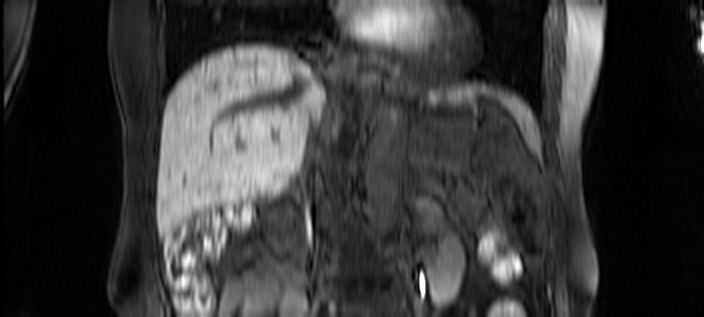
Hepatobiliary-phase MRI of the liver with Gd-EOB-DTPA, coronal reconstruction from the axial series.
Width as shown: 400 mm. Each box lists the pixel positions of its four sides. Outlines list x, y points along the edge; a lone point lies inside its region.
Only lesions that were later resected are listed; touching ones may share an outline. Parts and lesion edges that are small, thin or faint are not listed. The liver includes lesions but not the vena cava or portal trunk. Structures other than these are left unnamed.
{"liver": "outline (253, 42) (259, 48) (281, 48) (291, 58) (300, 58) (323, 91) (319, 120) (311, 122) (297, 172) (282, 189) (265, 189) (263, 194) (245, 194) (242, 200) (221, 200) (218, 205) (197, 205) (171, 228) (170, 237) (161, 237) (158, 181) (164, 117) (172, 91) (205, 58) (224, 53) (226, 48) (250, 48)", "spleen": "outline (492, 107) (513, 122) (523, 151) (537, 165) (547, 217) (539, 239) (545, 244) (542, 253) (523, 253) (512, 233) (504, 231) (496, 209) (504, 202) (490, 194) (496, 186) (484, 178)"}